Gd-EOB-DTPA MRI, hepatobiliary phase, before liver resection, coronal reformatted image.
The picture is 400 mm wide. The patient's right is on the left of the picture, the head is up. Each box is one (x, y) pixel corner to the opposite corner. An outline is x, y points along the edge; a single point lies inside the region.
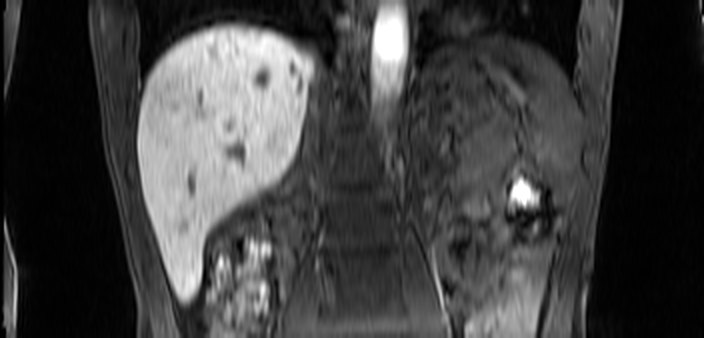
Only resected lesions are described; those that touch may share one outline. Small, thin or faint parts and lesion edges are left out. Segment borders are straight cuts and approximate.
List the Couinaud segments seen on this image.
S6 and S7.
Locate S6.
Outline 138,148 297,148 280,184 274,189 261,189 252,200 245,200 236,210 231,210 225,220 213,228 203,249 199,294 188,305 181,305 176,299 162,262 142,194 142,180 138,178.
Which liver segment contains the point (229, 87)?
S7.